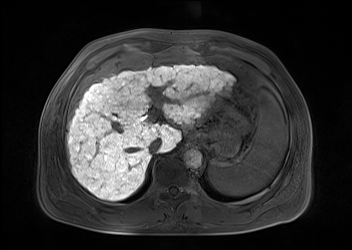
Gd-EOB-DTPA MRI, hepatobiliary phase, before liver resection, axial image.
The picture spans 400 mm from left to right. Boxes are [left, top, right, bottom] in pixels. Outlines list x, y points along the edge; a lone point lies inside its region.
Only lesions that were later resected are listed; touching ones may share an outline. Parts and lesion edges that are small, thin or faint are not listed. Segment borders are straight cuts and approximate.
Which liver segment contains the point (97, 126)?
Segment VIII.
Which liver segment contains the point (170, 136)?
Segment I.
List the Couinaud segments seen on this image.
Segments I, III, IV, VII and VIII.
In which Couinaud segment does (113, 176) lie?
Segment VII.